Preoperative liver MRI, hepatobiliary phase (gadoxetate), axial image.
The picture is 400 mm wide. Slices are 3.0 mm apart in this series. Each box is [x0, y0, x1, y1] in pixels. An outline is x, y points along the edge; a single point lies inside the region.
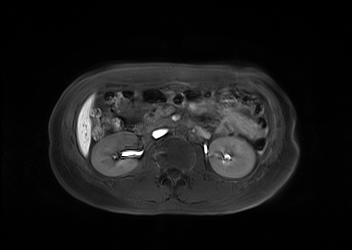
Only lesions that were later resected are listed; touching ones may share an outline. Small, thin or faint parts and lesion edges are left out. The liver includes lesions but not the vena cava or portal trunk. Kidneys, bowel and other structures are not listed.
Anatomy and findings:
- Liver: outline 93,93 94,93 94,98 89,109 90,141 87,156 84,156 77,140 77,119 84,103
- Right paraspinal musculature: (147, 189)
- Left paraspinal musculature: (201, 190)
This slice passes through no resected lesion.